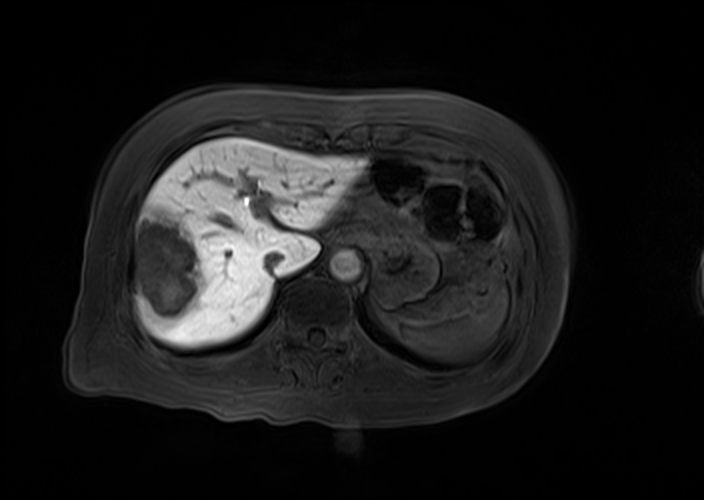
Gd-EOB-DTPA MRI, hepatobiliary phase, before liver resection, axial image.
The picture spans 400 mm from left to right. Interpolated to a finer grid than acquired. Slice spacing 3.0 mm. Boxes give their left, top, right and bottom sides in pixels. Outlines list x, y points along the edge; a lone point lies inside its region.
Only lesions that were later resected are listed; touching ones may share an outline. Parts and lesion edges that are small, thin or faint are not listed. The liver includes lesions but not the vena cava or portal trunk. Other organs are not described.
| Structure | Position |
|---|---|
| liver | outline (228, 136) (257, 138) (320, 158) (365, 158) (365, 165) (339, 196) (329, 217) (307, 229) (280, 223) (274, 217) (276, 196) (254, 187) (253, 215) (258, 220) (282, 232) (311, 236) (319, 251) (301, 269) (273, 276) (271, 295) (261, 315) (243, 331) (205, 345) (176, 345) (154, 335) (134, 311) (134, 228) (150, 188) (174, 162) (196, 146) |
| spleen | outline (500, 290) (505, 292) (505, 313) (499, 318) (495, 331) (490, 331) (489, 337) (471, 353) (432, 355) (406, 337) (406, 330) (437, 330) (440, 326) (463, 322) (485, 308) (490, 294) |
| lesion | outline (144, 220) (169, 220) (179, 224) (181, 235) (193, 242) (201, 266) (193, 299) (173, 317) (156, 315) (140, 289) (136, 242) (138, 226); measuring 58 mm on this slice; darker than the surrounding parenchyma |